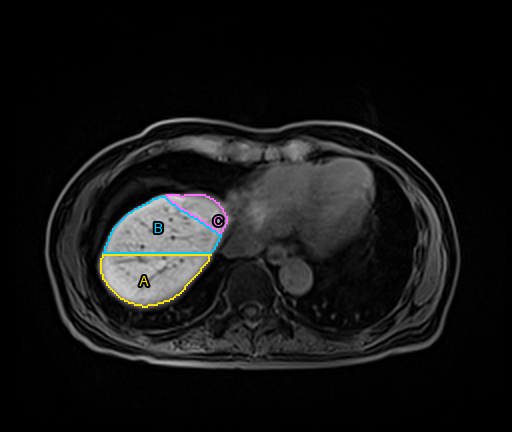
Gd-EOB-DTPA MRI, hepatobiliary phase, before liver resection, axial image, with lettered outlines.
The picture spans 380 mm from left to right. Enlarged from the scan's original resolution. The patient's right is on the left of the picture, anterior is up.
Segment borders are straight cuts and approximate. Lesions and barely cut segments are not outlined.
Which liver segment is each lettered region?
A: Couinaud segment VII
B: Couinaud segment VIII
C: Couinaud segment IV